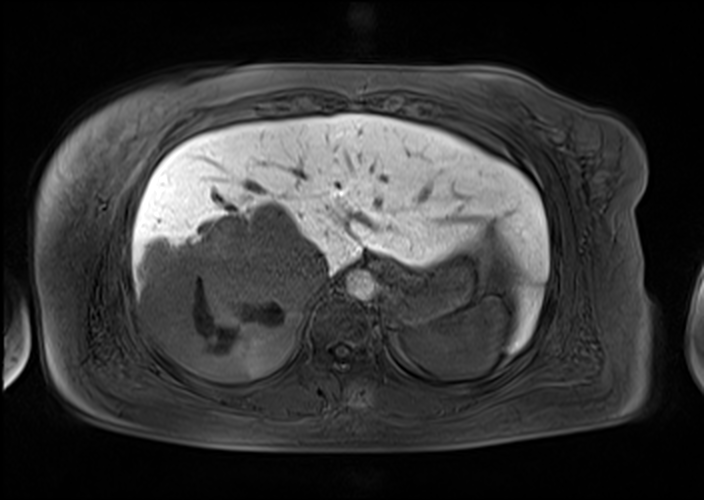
Hepatobiliary-phase MRI of the liver with Gd-EOB-DTPA, axial image.
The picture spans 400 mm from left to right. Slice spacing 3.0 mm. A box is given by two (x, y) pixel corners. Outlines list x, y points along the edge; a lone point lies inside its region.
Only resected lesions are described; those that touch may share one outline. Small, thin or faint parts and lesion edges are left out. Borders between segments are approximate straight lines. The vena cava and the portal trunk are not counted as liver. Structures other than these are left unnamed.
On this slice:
- Liver: (130, 112)-(549, 379)
- Spleen: (404, 296)-(509, 377)
- Lesion: (134, 206)-(317, 379); located in segment VII, extending into segment VIII; measuring 106 mm on this slice; hypointense to the surrounding liver